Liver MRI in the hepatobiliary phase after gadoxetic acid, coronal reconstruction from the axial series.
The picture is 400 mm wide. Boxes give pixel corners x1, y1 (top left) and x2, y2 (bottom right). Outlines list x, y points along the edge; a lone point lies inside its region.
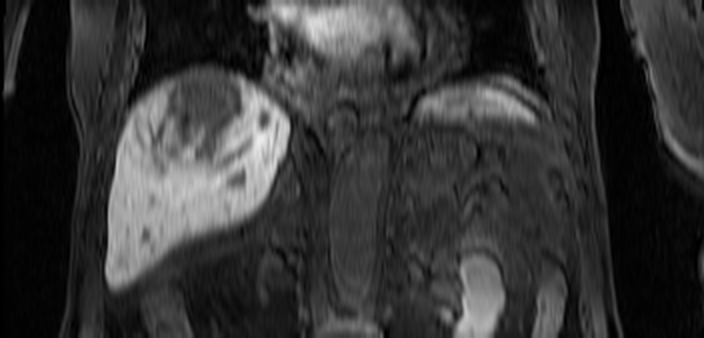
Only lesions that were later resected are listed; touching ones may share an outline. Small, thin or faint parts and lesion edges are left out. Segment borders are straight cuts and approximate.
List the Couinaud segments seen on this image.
Segments 2, 5, 6, 7 and 8.
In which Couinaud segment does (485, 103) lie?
Segment 2.
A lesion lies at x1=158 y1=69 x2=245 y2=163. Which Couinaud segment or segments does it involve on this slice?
Segment 8.
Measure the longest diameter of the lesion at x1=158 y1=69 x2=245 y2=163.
About 61 mm.
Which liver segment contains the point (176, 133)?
Segment 8.
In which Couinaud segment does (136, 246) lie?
Segment 6.